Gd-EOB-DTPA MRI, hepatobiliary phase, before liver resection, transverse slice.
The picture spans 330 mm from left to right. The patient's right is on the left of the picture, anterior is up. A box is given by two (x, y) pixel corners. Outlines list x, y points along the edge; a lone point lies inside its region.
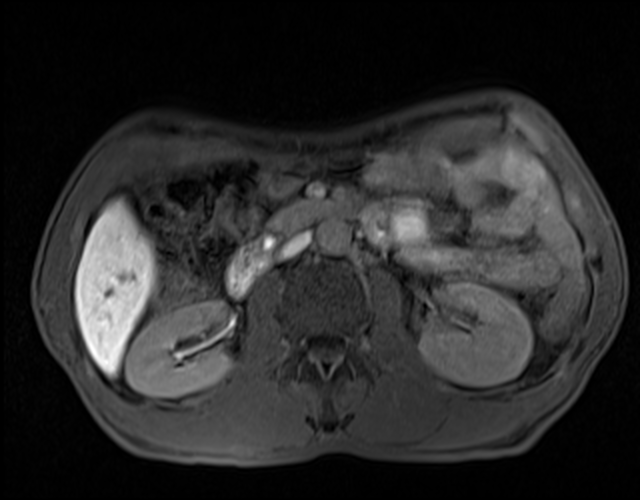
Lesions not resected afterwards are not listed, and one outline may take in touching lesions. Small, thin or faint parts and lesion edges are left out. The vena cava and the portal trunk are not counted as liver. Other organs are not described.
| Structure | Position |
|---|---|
| liver | (74, 194)-(155, 379) |
| right paraspinal muscle group | (138, 374)-(319, 447) |
| left paraspinal muscle group | (396, 406) |